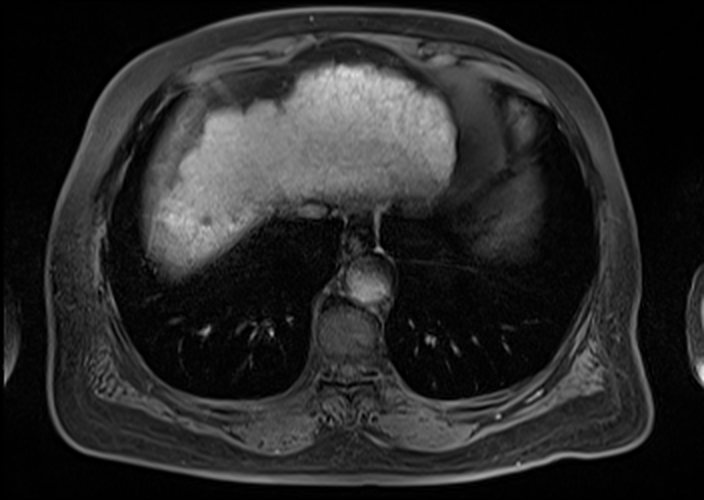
Gd-EOB-DTPA MRI, hepatobiliary phase, before liver resection, axial image.
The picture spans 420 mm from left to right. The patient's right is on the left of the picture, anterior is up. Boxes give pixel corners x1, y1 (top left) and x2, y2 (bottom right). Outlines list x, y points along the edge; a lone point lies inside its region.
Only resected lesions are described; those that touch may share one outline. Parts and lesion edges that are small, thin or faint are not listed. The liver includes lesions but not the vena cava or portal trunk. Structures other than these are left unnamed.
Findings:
- Liver: outline 344,64 397,74 445,106 455,141 453,167 441,193 416,197 373,177 311,193 286,193 260,203 249,225 195,263 170,261 156,235 158,206 176,197 184,177 182,162 202,147 208,118 224,110 241,110 245,116 260,104 281,110 300,76